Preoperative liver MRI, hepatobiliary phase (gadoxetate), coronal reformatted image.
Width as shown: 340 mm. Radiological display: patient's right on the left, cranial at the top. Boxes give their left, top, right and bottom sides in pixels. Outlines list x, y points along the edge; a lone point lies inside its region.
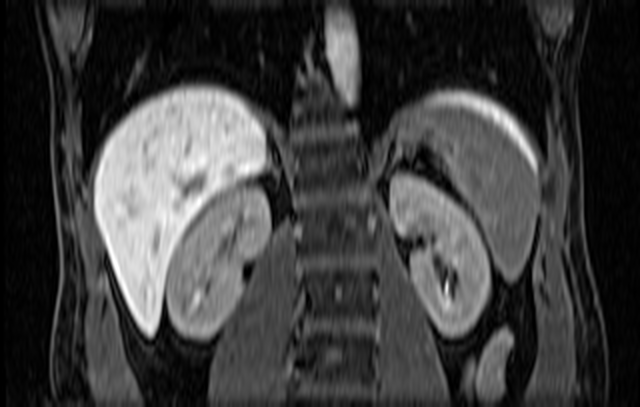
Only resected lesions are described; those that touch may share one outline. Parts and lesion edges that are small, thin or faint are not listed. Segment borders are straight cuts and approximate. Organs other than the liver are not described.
Couinaud segment II lies at outline (445, 90) (472, 90) (475, 96) (486, 96) (489, 102) (496, 102) (505, 113) (510, 113) (511, 117) (491, 118) (488, 112) (475, 112) (472, 106) (449, 106) (446, 101) (430, 100) (431, 96) (442, 96). Couinaud segment III: outline (511, 118) (517, 120) (519, 128) (523, 131) (525, 145) (531, 148) (533, 154) (532, 157) (528, 156) (524, 151) (524, 148) (520, 145) (520, 142) (514, 135) (510, 134) (508, 129) (503, 129) (502, 125) (496, 122) (496, 119). Couinaud segment VI: outline (101, 164) (261, 164) (256, 174) (247, 174) (234, 186) (215, 191) (187, 221) (165, 272) (159, 320) (152, 333) (144, 332) (130, 309) (98, 224) (94, 193). Couinaud segment VII is seen at outline (183, 85) (210, 85) (212, 90) (228, 90) (231, 96) (238, 96) (261, 125) (265, 137) (263, 162) (102, 163) (106, 142) (117, 124) (135, 107) (160, 96) (163, 90) (181, 90).
No lesion that was later resected is cut by this slice.